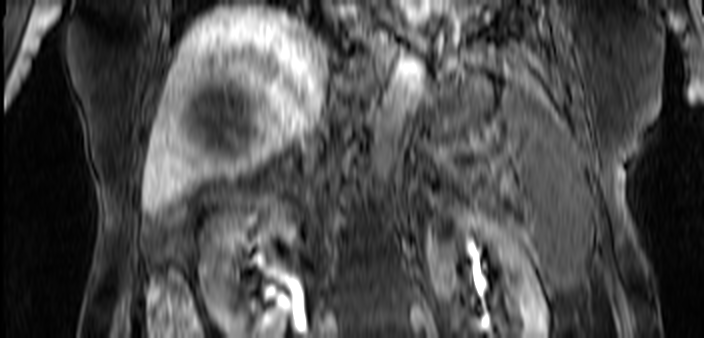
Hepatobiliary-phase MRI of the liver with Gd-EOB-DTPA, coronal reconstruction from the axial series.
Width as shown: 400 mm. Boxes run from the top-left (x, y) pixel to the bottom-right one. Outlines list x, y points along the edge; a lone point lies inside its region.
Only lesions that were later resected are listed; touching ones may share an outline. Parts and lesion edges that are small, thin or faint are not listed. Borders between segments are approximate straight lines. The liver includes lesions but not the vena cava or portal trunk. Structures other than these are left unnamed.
The liver is seen at outline 218,11 267,11 291,32 298,32 309,48 323,54 325,83 317,120 302,142 292,142 281,157 257,168 250,179 221,184 218,189 191,189 160,216 147,216 142,209 142,175 164,85 194,27 203,26. Spleen: outline 513,90 541,91 551,120 563,141 569,143 571,162 585,191 587,246 577,278 570,284 553,284 542,267 536,241 536,202 506,141 510,112 504,101. Liver lesion: outline 201,74 234,74 247,80 243,88 253,96 251,104 257,112 251,135 263,141 249,143 242,168 227,168 210,157 198,157 182,135 180,117 188,104 186,96 194,93, lying in segments VI and VII, measuring 58 mm on this slice, darker than the surrounding parenchyma.